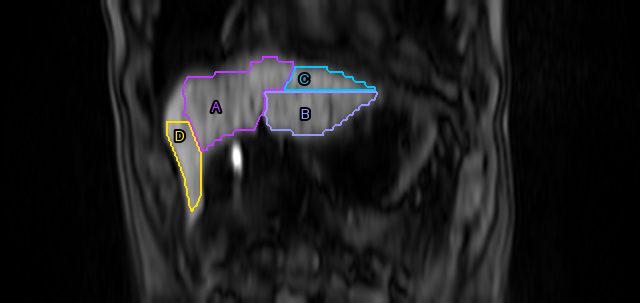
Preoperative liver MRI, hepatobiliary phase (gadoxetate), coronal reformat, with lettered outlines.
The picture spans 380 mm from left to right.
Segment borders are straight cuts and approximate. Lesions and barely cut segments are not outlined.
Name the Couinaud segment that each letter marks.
A: segment 4
B: segment 3
C: segment 2
D: segment 5